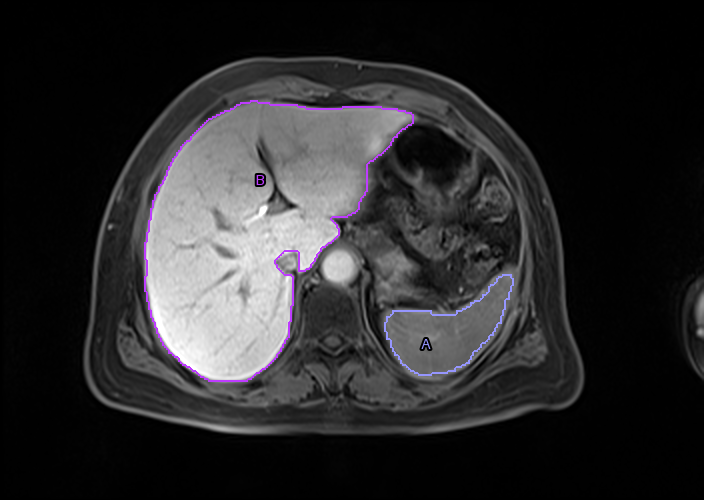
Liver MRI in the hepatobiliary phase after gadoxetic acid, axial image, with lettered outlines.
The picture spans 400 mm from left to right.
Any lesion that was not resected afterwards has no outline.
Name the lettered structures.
A: spleen
B: liver